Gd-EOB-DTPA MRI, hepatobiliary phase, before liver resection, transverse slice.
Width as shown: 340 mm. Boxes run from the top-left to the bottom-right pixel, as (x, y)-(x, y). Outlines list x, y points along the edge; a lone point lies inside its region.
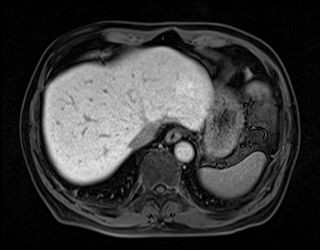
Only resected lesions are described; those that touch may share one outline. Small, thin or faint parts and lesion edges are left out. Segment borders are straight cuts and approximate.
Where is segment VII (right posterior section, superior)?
Outline (68, 136) (136, 136) (129, 145) (129, 151) (110, 173) (93, 181) (80, 182) (70, 179) (53, 163) (45, 141) (45, 137).
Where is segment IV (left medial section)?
Outline (130, 51) (138, 52) (139, 55) (142, 92) (142, 129) (57, 77) (62, 72) (75, 65) (84, 62) (99, 62) (104, 64) (121, 54).
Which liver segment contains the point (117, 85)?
Segment IV (left medial section).
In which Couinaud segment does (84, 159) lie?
Segment VII (right posterior section, superior).
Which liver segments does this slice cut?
Segments II, IV, VII and VIII.